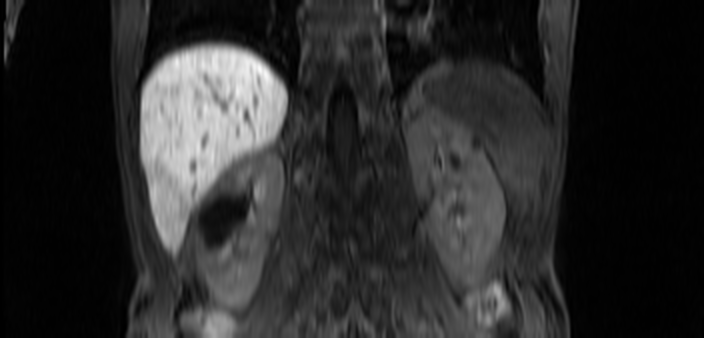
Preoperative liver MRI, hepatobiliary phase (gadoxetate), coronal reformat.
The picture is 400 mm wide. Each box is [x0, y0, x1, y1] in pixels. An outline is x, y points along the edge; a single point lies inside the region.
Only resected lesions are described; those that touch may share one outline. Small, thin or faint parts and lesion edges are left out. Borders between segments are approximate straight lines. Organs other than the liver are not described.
Findings:
- S6: (180, 163)
- S7: (200, 87)